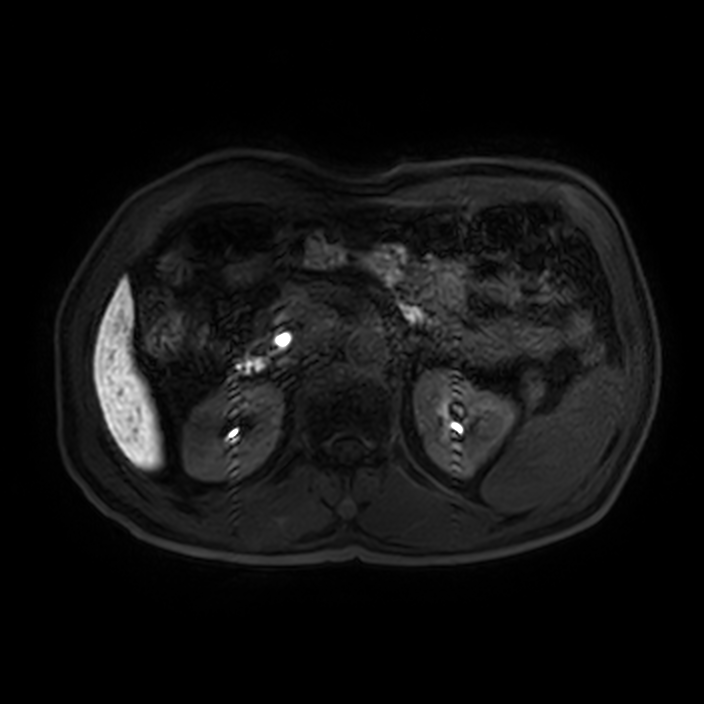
Hepatobiliary-phase MRI of the liver with Gd-EOB-DTPA, axial image.
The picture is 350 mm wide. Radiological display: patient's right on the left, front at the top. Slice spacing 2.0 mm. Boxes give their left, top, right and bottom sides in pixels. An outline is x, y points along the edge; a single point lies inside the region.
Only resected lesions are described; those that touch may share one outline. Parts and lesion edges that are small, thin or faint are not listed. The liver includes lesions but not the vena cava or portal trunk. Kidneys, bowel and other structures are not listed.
The liver lies at outline (126, 272) (133, 302) (133, 335) (127, 353) (135, 362) (137, 381) (155, 422) (159, 461) (153, 467) (134, 463) (118, 445) (104, 417) (94, 375) (96, 336) (104, 321) (106, 304). The spleen lies at outline (596, 370) (611, 370) (615, 376) (615, 405) (599, 455) (577, 479) (537, 503) (519, 509) (490, 503) (484, 497) (490, 470) (530, 424) (553, 416). Right paraspinal muscle group (erector spinae): outline (300, 474) (307, 476) (312, 488) (326, 478) (339, 482) (341, 499) (333, 505) (327, 497) (321, 500) (335, 514) (327, 527) (290, 537) (285, 543) (238, 543) (202, 531) (204, 522) (211, 522). Left paraspinal muscle group (erector spinae): outline (394, 472) (411, 478) (462, 514) (485, 522) (485, 531) (448, 537) (443, 543) (404, 543) (370, 531) (364, 527) (362, 516) (372, 498) (360, 501) (356, 497) (356, 482) (360, 476) (373, 476) (383, 486).
No resected lesion lies on this slice.